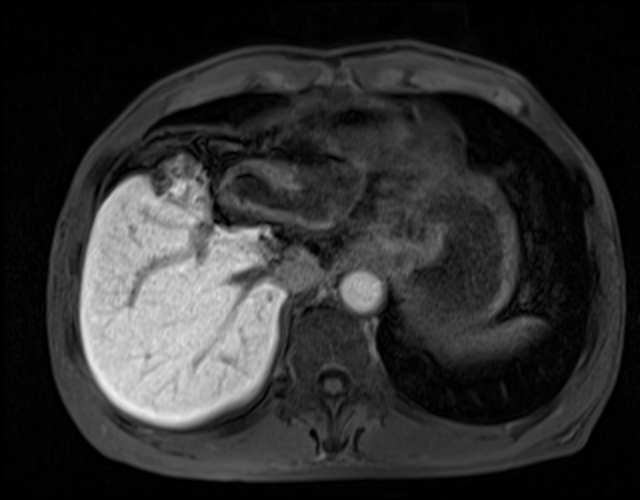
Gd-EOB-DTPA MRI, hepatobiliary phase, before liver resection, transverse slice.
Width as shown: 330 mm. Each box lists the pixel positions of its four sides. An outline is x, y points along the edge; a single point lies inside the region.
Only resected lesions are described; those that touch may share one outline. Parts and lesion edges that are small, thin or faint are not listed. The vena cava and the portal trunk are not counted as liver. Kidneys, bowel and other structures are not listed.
Liver: left=78, top=152, right=287, bottom=427. The spleen occupies outline (528, 316) (535, 320) (535, 327) (528, 331) (517, 345) (510, 345) (495, 353) (479, 357) (462, 357) (450, 353) (446, 349) (446, 344) (450, 340) (463, 338) (466, 334) (487, 332) (492, 328) (499, 328).
This slice passes through no resected lesion.